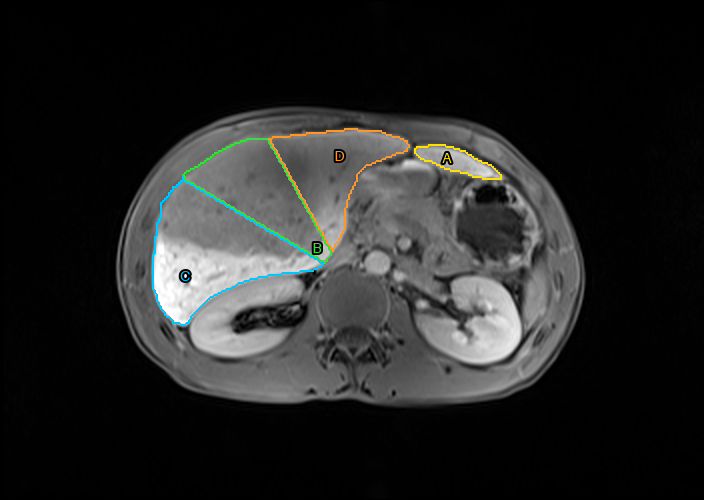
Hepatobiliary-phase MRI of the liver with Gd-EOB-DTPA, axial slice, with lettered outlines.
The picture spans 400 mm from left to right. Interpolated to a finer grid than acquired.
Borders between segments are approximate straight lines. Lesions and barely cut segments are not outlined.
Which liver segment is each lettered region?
A: Couinaud segment III
B: Couinaud segment V
C: Couinaud segment VI
D: Couinaud segment IV